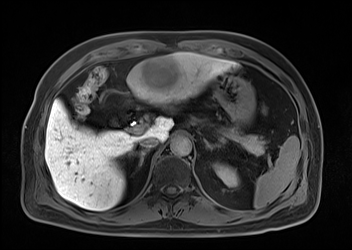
Liver MRI in the hepatobiliary phase after gadoxetic acid, transverse slice.
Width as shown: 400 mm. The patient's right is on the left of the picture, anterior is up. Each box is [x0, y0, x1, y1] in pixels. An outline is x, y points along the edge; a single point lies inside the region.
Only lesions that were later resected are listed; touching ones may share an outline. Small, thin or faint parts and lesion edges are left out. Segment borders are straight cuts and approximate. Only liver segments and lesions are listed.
{"segment I (caudate lobe)": "outline 160,116 172,118 173,125 169,129 167,137 163,141 155,136 149,136 139,140 138,137 146,133 149,128 151,127 152,125 155,124 155,119", "segment III (left lateral section, inferior)": "outline 177,52 195,52 207,55 208,57 234,61 238,63 239,67 213,78 201,89 197,95 191,98 182,99 165,105 152,105 140,100 127,83 127,77 130,71 147,58 169,55", "segment V (right anterior section, inferior)": "outline 57,99 62,101 65,110 69,114 71,119 79,126 86,127 95,133 120,130 129,136 137,137 138,140 131,149 122,154 44,159 47,121 50,116 52,104", "segment VI (right posterior section, inferior)": "outline 118,155 120,155 116,160 116,165 121,170 125,178 124,193 115,205 106,210 86,209 62,196 55,188 52,175 45,161 45,160 50,159", "focal liver lesion": "outline 163,57 172,58 177,65 178,76 176,81 170,88 164,91 148,90 141,82 141,67 148,60; lying in segment III; longest diameter 46 mm here; hypointense to the surrounding liver"}